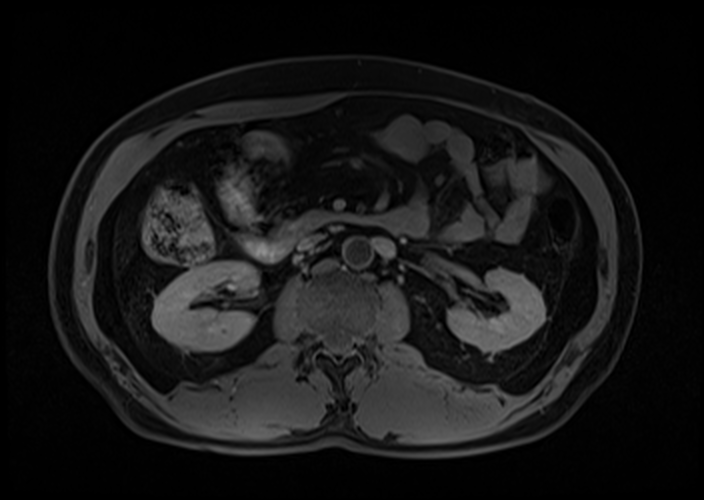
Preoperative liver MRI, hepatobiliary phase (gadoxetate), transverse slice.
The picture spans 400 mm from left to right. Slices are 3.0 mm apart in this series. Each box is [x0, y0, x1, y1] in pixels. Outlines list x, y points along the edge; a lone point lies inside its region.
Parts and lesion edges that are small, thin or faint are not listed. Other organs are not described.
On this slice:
- Right paraspinal musculature: [174, 368, 331, 435]
- Left paraspinal musculature: [346, 368, 501, 439]